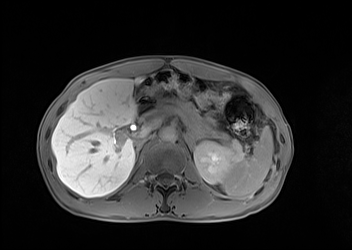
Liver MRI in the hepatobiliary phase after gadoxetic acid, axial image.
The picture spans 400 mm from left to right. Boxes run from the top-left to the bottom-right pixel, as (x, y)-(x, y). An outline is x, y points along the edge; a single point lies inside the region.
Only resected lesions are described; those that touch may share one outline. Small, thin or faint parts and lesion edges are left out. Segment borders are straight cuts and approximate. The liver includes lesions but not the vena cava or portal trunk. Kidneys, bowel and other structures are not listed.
The liver lies at (52, 79)-(135, 197). Spleen: outline (267, 126) (271, 134) (272, 149) (262, 178) (246, 193) (232, 194) (227, 187) (228, 179) (248, 160) (248, 158) (251, 157) (253, 149) (255, 148) (257, 141) (260, 139) (261, 133). Right back muscle group (paraspinal): (95, 190)-(162, 217). Left back muscle group (paraspinal): (168, 189)-(241, 216).
No resected lesion lies on this slice.